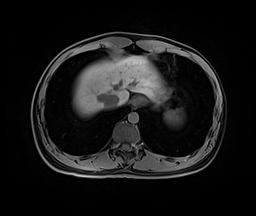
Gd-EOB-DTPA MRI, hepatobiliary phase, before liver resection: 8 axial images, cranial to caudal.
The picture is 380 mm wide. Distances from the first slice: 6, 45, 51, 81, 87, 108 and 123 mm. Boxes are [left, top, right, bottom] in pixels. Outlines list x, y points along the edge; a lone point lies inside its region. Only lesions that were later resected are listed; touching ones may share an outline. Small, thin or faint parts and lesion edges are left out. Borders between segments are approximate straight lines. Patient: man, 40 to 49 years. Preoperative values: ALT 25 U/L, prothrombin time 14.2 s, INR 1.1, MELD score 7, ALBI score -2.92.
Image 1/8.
Cuts segments I, II, IV, VII and VIII.
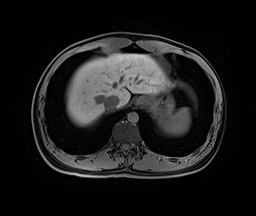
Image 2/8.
Cuts segments I, II, IV, VII and VIII.
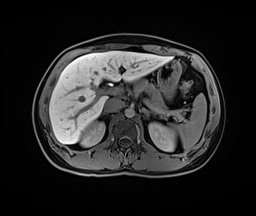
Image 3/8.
Cuts segments III, IV, V and VI.
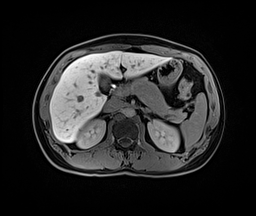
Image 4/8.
Cuts segments III, IV, V and VI.
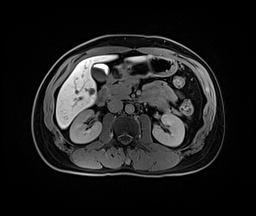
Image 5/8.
Cuts segments III, IV, V and VI. Liver lesion at [88, 88, 94, 95], lying in segment V, measuring 13 mm on this slice, darker than the surrounding parenchyma.
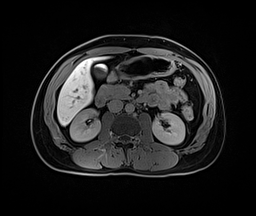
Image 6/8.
Cuts segments V and VI.
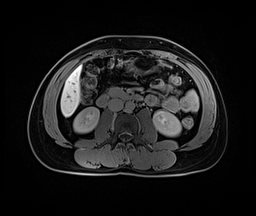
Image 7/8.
Cuts the liver.
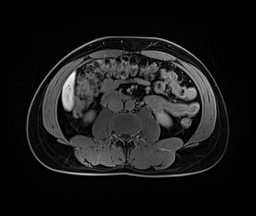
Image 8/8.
Cuts the liver.
Impression: liver lesion in segment V, up to 13 mm across; later resected. Histology of the resected specimen: hepatocellular carcinoma. Pathology of the surrounding liver: fibrosis or cirrhosis.
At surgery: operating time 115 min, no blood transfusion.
No post-hepatectomy liver failure of grade B or C was recorded.